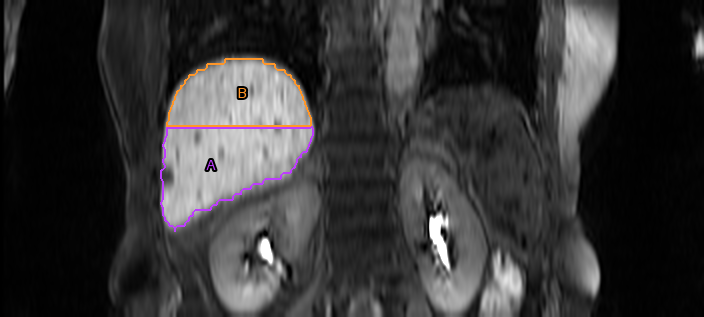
Gd-EOB-DTPA MRI, hepatobiliary phase, before liver resection, coronal reconstruction from the axial series, with regions outlined and lettered.
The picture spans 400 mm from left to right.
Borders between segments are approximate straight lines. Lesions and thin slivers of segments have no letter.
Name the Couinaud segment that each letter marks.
A: segment VI
B: segment VII